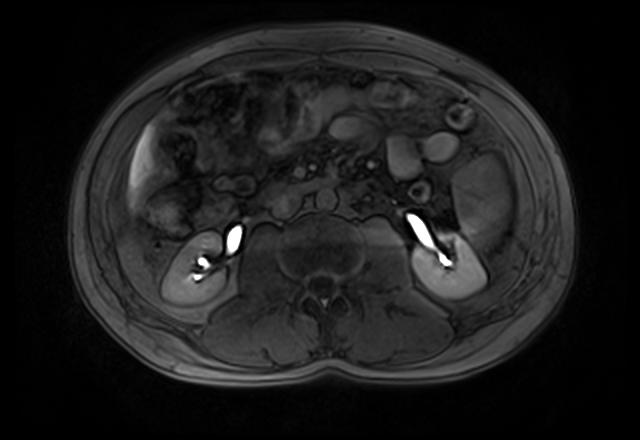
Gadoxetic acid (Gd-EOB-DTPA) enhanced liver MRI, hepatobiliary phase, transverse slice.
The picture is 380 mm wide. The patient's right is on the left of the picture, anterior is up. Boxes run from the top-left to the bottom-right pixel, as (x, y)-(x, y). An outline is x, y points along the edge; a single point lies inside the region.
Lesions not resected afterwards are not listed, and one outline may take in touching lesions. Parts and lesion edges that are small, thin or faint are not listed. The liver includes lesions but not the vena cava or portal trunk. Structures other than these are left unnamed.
The liver lies at (140, 165). The spleen occupies outline (486, 154) (497, 160) (511, 186) (511, 221) (491, 247) (478, 249) (458, 227) (452, 180) (462, 164). Right paraspinal muscle group (erector spinae): outline (286, 310) (315, 320) (317, 335) (321, 336) (321, 347) (313, 352) (305, 365) (232, 365) (231, 361) (208, 355) (202, 345) (206, 328) (211, 328) (214, 322) (261, 320). The left paraspinal muscle group (erector spinae) occupies outline (366, 302) (375, 302) (376, 306) (399, 312) (402, 316) (422, 320) (441, 318) (455, 332) (453, 341) (429, 359) (407, 363) (392, 363) (389, 359) (352, 359) (338, 345) (336, 320) (352, 310) (363, 310).